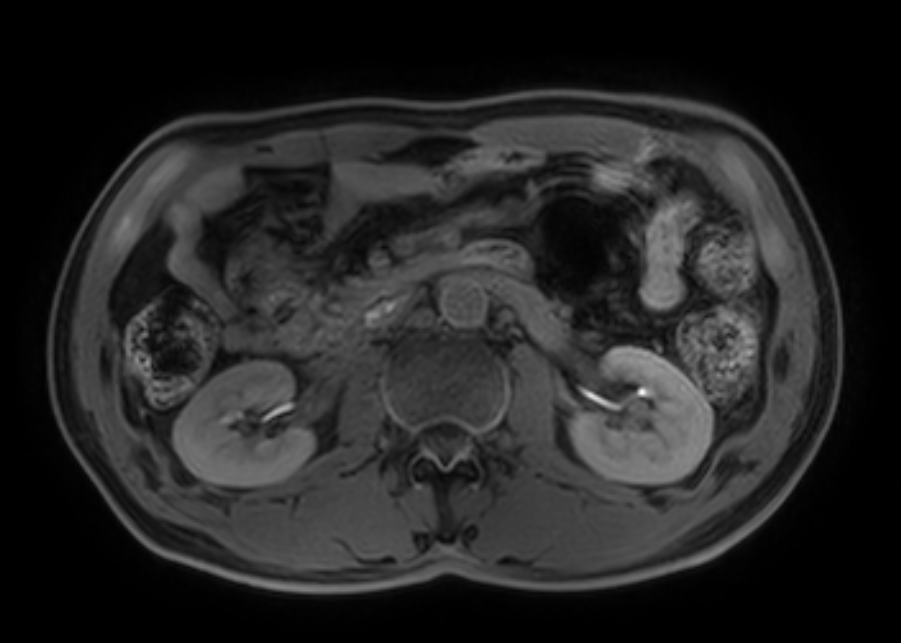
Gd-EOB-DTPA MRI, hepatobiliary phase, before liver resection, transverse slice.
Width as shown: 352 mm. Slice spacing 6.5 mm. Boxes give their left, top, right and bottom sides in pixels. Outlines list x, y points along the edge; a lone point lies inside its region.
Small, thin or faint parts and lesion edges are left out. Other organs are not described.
{"right paraspinal muscle group (erector spinae)": "left=227, top=471, right=438, bottom=565", "left paraspinal muscle group (erector spinae)": "left=457, top=476, right=659, bottom=564"}